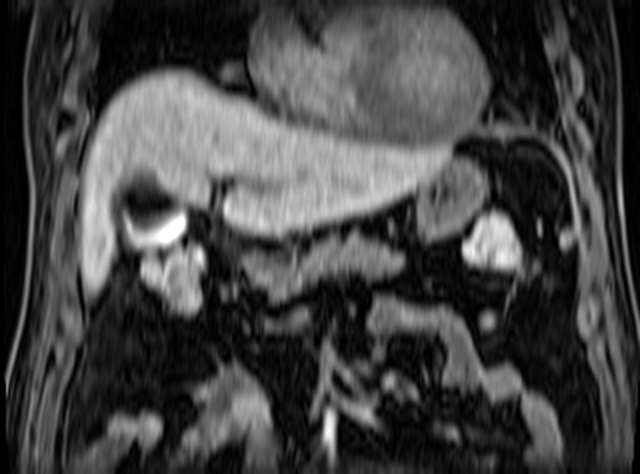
Gadoxetic acid (Gd-EOB-DTPA) enhanced liver MRI, hepatobiliary phase, coronal reformatted image.
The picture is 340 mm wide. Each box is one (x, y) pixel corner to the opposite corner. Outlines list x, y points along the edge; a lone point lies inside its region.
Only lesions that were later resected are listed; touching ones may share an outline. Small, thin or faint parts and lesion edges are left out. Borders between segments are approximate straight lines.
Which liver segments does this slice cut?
Couinaud segments II, III, IV, V and VIII.
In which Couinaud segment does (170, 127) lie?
Couinaud segment IV.
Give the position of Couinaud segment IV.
Outline 151,72 190,72 221,99 242,99 263,119 271,119 273,130 258,164 244,177 213,177 206,203 183,203 180,196 163,190 156,177 122,176 112,106 127,86 148,79.
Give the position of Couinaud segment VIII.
Outline 110,106 113,113 113,123 115,126 115,149 121,166 121,176 86,177 86,166 88,162 86,153 94,143 96,133 100,130 102,120 110,110.